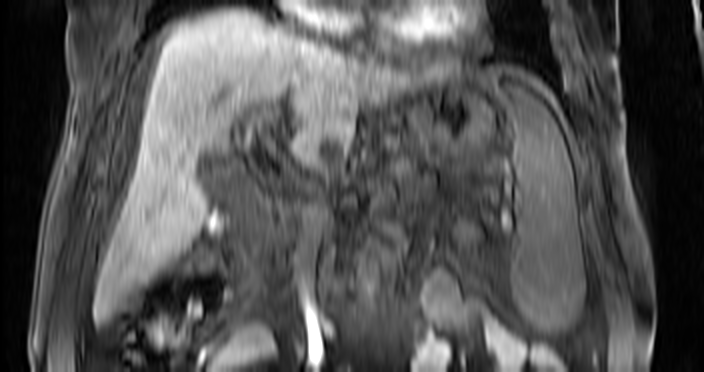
Preoperative liver MRI, hepatobiliary phase (gadoxetate), coronal reformat.
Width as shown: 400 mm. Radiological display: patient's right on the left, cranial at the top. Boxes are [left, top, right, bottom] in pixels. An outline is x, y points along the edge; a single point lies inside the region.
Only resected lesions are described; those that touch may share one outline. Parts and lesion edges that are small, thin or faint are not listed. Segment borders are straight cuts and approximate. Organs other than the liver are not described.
Segment I is seen at outline 300,122 355,123 351,149 338,168 305,168 302,162 294,161 288,146. Segment II occupies outline 307,46 335,47 367,64 394,64 415,76 451,79 425,80 382,104 359,104 353,121 293,121 284,106 300,85 302,65 310,56. Segment IV lies at outline 253,11 287,35 310,41 305,47 309,56 283,109 275,115 237,115 227,143 210,144 208,123 222,114 210,100 222,91 226,65 244,62 240,47 246,45 246,18. Segment V occupies outline 146,110 221,111 207,123 209,144 203,146 195,164 207,213 190,249 166,266 157,266 144,284 135,284 134,295 126,291 115,303 109,324 94,324 92,309 102,263 130,190. Segment VIII lies at outline 203,6 253,7 245,18 245,45 239,47 243,62 225,65 221,91 213,92 209,100 213,109 146,109 162,42 175,23 182,23. The lesion is seen at outline 319,134 340,134 345,140 343,161 338,168 320,167 316,155 316,146 320,143, located in segment I, measuring 22 mm on this slice, hypointense to the surrounding liver.